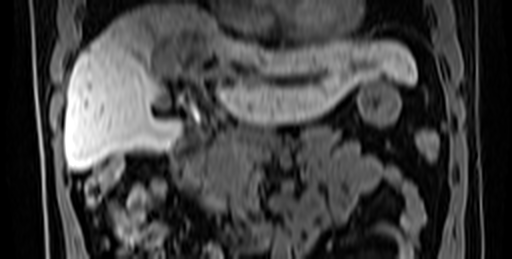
Hepatobiliary-phase MRI of the liver with Gd-EOB-DTPA, coronal reformat.
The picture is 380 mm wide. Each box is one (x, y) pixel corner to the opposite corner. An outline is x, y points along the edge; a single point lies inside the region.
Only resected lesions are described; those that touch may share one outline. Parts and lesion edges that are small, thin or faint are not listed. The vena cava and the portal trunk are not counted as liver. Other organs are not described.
The liver is seen at box (64, 4) to (417, 169). Focal liver lesion: outline 185,28 205,29 205,47 211,55 208,60 201,61 201,75 189,76 186,80 173,80 170,76 157,76 151,72 150,53 154,45 162,43 160,37 173,36 175,32 183,32, measuring 51 mm on this slice, hypointense to the surrounding liver.